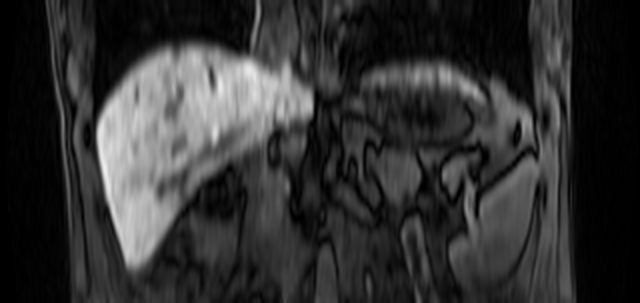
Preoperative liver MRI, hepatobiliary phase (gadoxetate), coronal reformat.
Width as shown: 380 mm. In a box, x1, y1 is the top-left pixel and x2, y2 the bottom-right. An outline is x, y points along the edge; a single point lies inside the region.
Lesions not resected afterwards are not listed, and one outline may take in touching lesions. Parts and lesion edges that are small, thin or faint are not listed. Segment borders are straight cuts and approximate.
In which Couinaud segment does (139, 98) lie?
S7.
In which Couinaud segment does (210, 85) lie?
S8.
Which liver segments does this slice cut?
S1, S2, S5, S6, S7 and S8.
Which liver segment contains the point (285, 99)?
S1.
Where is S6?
Outline 99,121 169,121 171,135 187,152 203,157 205,162 221,162 185,193 169,225 140,267 126,266 114,225 98,155.
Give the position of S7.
Outline 187,40 197,41 195,49 175,66 161,92 169,107 169,120 100,120 112,92 138,61 144,61 152,51 160,51 163,45 185,45.